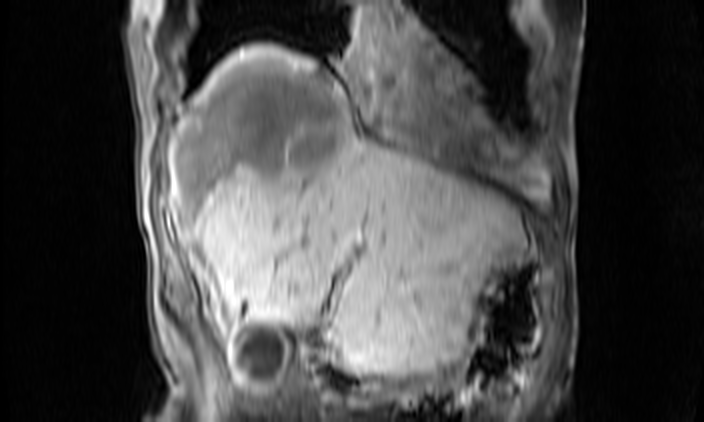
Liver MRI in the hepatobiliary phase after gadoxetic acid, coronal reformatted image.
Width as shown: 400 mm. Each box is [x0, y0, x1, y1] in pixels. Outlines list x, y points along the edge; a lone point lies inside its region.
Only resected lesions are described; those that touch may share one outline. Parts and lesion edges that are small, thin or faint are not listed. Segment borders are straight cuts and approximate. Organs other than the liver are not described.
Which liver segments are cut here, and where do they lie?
Segment 2 lies at (427, 211). Segment 3 lies at (397, 313). Segment 4 lies at (329, 194). Segment 5: (238, 289). Segment 8: (222, 159). Hepatic lesion: [172, 63, 351, 247], located in segment 8 with extension into segment 4, 123 mm across on this slice, darker than the surrounding parenchyma.